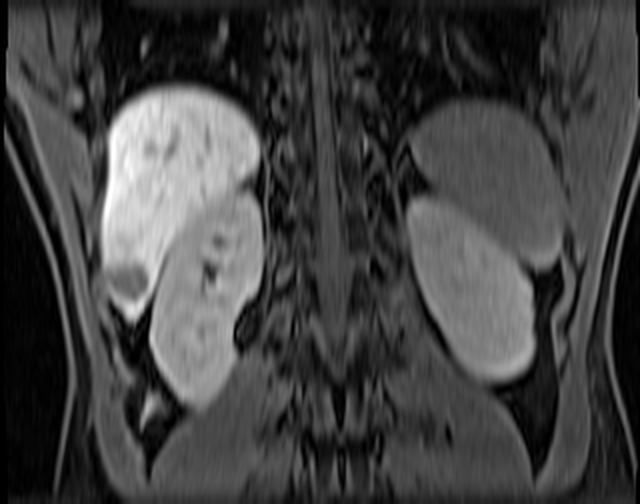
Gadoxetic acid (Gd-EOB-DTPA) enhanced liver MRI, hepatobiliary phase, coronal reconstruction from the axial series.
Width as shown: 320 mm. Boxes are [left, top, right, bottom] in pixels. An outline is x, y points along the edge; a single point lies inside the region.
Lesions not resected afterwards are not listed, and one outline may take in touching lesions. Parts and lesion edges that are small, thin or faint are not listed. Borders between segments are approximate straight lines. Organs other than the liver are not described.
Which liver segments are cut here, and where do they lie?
Segment 6 lies at (139, 224). Segment 7 is seen at (170, 139). Liver lesion 1 occupies [102, 266, 155, 300], lying in segment 6, measuring 27 mm on this slice, hypointense to the surrounding liver. Liver lesion 2 is seen at [144, 133, 157, 160], in segment 7, 15 mm across on this slice.